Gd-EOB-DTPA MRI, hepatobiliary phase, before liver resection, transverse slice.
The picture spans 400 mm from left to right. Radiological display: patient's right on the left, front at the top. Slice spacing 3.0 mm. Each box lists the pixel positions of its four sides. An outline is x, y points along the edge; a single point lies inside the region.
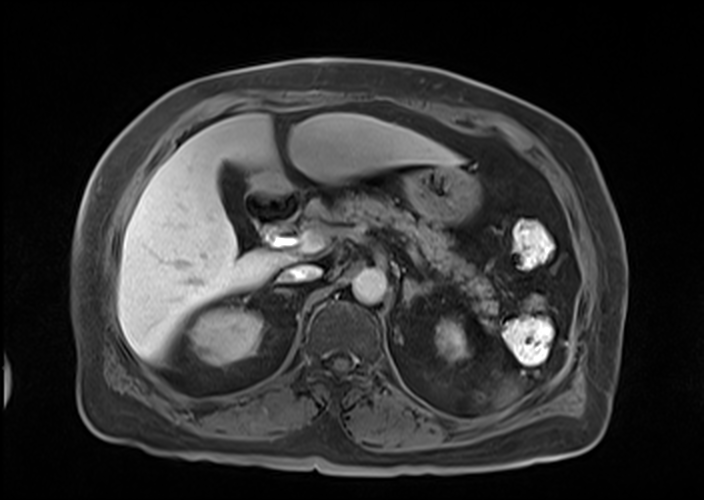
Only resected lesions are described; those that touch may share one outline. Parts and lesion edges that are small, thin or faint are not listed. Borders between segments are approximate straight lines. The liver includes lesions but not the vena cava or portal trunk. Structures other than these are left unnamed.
{"liver": "outline (246, 114) (271, 116) (271, 141) (279, 161) (267, 169) (248, 171) (235, 159) (226, 159) (219, 168) (219, 193) (235, 232) (237, 253) (243, 256) (265, 250) (297, 256) (297, 261) (278, 265) (271, 279) (261, 285) (218, 295) (194, 307) (165, 348) (163, 361) (144, 359) (132, 349) (118, 323) (118, 274) (126, 226) (162, 164) (202, 130) and outline (326, 112) (363, 114) (409, 128) (443, 144) (460, 158) (465, 158) (465, 163) (406, 163) (354, 173) (337, 181) (314, 179) (290, 161) (290, 130) (296, 124)", "spleen": "outline (506, 384) (517, 384) (519, 391) (507, 405) (498, 405) (496, 398) (500, 395) (500, 388)", "right paraspinal muscle group (erector spinae)": "outline (278, 388) (289, 390) (294, 402) (302, 396) (309, 398) (317, 413) (299, 429) (263, 435) (220, 435) (202, 425) (204, 416) (225, 412) (228, 408) (237, 410) (244, 402)", "left paraspinal muscle group (erector spinae)": "outline (352, 388) (361, 392) (357, 400) (360, 408) (371, 410) (374, 396) (385, 392) (401, 400) (414, 416) (430, 424) (437, 422) (445, 437) (433, 445) (417, 447) (354, 441) (348, 429) (352, 410) (340, 407)"}